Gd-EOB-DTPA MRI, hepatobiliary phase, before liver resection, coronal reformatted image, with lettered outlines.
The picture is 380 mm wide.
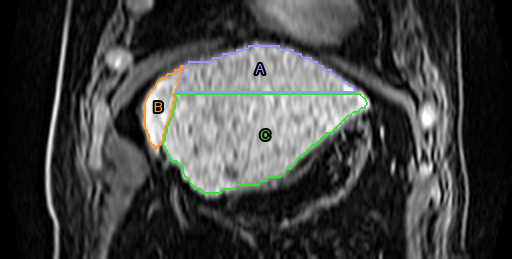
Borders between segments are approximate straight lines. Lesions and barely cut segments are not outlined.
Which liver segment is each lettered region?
A: segment 2
B: segment 4
C: segment 3